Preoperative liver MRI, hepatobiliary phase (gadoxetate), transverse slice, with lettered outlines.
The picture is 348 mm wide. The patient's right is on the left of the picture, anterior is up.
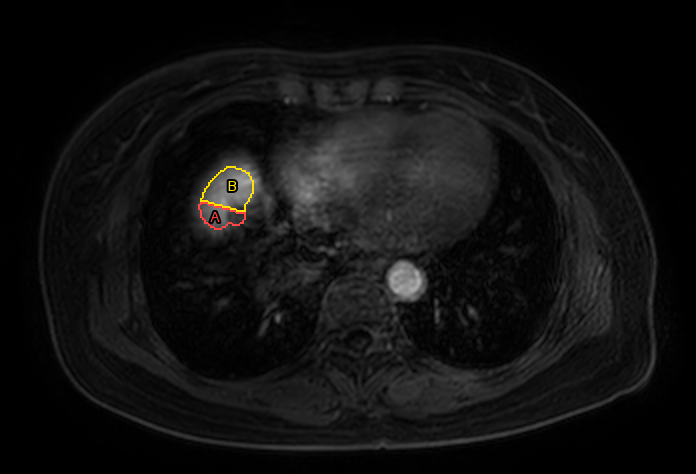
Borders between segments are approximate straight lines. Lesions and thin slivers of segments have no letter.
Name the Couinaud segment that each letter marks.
A: segment VIII (right anterior section, superior)
B: segment IV (left medial section)